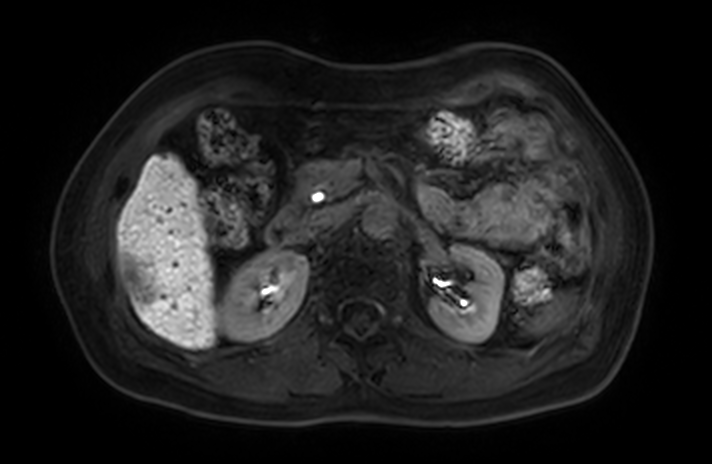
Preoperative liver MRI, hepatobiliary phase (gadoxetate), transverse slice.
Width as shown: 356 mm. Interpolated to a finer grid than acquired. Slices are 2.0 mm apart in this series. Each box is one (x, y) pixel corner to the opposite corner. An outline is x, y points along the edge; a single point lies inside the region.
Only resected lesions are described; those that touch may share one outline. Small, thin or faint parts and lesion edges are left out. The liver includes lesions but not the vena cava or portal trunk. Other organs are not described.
{"liver": "(118, 156) to (213, 347)", "spleen": "outline 566,292 573,292 577,296 577,301 573,304 571,313 565,319 556,323 551,329 532,331 530,322 548,306 553,306 554,302 557,302", "right paraspinal musculature": "(212, 338) to (355, 399)", "left paraspinal musculature": "(376, 338) to (525, 395)", "lesion": "(122, 252) to (155, 303); longest diameter 29 mm here; darker than the surrounding parenchyma"}